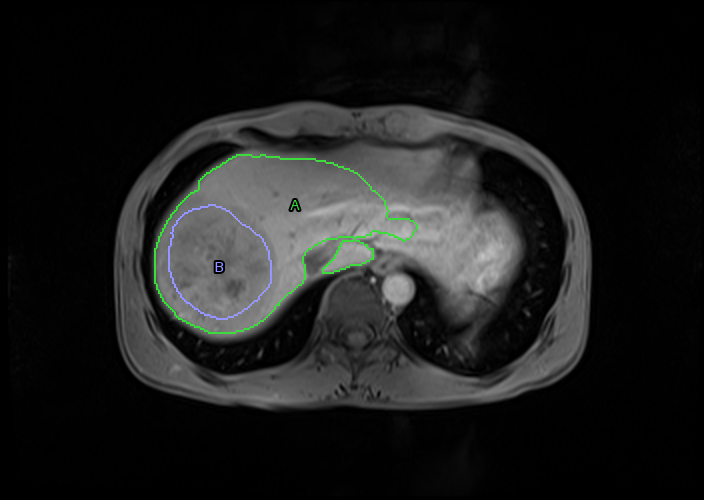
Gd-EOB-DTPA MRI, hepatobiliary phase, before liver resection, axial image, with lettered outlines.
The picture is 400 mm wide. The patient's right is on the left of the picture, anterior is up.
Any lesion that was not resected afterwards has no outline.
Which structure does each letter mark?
A: liver
B: hepatic lesion (later resected)